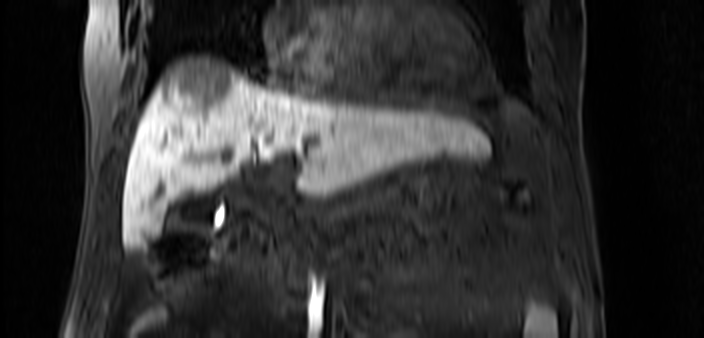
Gadoxetic acid (Gd-EOB-DTPA) enhanced liver MRI, hepatobiliary phase, coronal reconstruction from the axial series.
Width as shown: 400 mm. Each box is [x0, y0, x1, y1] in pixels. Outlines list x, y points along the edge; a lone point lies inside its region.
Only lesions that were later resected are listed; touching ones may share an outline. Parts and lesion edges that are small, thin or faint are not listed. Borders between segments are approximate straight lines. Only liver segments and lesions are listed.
Couinaud segment II lies at [296, 105, 491, 168]. Couinaud segment III occupies [298, 169, 387, 200]. Couinaud segment IV is seen at outline 229,79 244,79 253,90 298,95 315,104 301,107 307,112 307,130 295,143 297,157 245,157 226,183 224,170 234,162. Couinaud segment V: outline 125,179 225,180 225,183 217,184 214,189 201,189 199,194 183,194 169,207 158,237 149,237 144,247 125,247 122,225. Couinaud segment VIII: [126, 53, 241, 179]. Hepatic lesion: [160, 53, 237, 110], in Couinaud segment VIII, measuring 47 mm on this slice, hypointense relative to the liver.